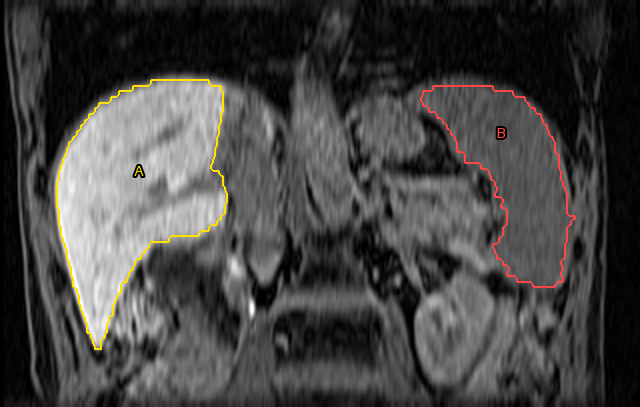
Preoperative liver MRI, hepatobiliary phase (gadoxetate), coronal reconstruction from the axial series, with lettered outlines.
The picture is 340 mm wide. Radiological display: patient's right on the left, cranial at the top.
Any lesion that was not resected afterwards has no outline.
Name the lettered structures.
A: liver
B: spleen